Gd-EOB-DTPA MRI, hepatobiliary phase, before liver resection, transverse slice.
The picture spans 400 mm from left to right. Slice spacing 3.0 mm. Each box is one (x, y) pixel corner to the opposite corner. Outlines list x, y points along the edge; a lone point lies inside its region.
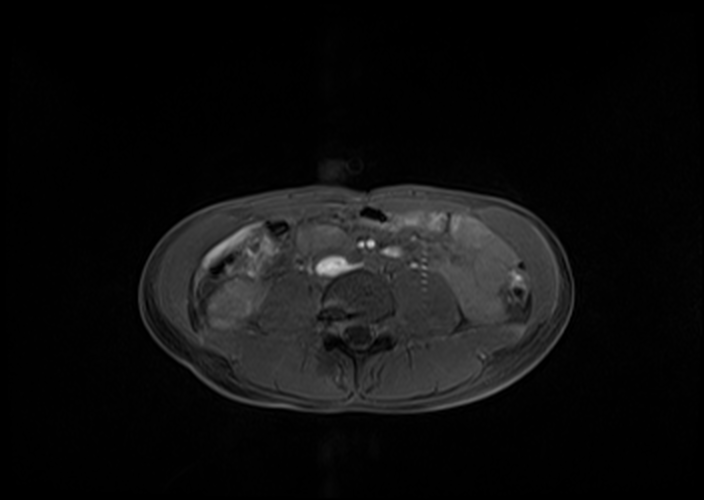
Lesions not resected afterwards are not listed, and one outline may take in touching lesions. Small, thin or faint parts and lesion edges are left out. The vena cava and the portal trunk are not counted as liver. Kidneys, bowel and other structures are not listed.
The liver is seen at outline 252,222 257,222 257,225 252,225 251,229 229,251 226,251 215,263 212,263 207,269 204,267 204,256 206,255 206,252 212,246 215,246 216,244 219,244 220,242 223,242 226,238 229,238 234,232 237,232 240,228 243,228 244,226 249,226.
This slice passes through no resected lesion.